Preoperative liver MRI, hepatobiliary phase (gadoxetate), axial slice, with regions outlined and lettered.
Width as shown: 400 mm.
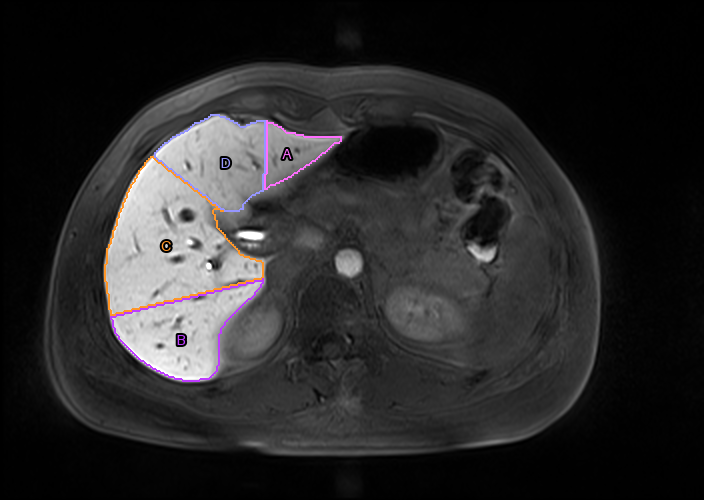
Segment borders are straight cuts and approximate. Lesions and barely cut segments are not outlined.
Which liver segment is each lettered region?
A: Couinaud segment III
B: Couinaud segment VI
C: Couinaud segment V
D: Couinaud segment IV